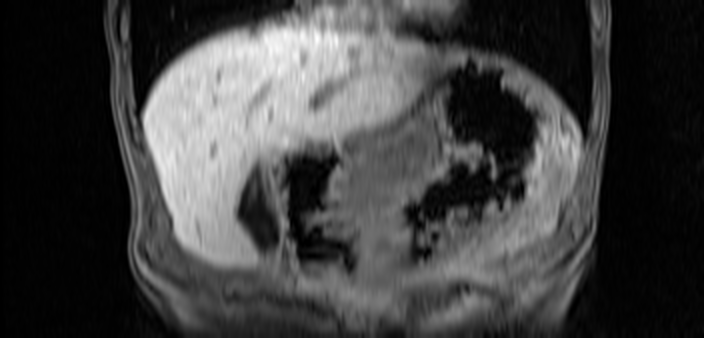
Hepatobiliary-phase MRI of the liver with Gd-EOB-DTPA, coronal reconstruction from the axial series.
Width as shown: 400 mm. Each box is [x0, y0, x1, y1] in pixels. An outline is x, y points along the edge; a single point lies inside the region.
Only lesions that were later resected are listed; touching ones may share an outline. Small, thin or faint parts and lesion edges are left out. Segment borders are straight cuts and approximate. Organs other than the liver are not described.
Segment II (left lateral section, superior): outline 348,37 351,42 414,42 425,54 425,72 431,77 419,85 414,100 328,99 336,80 348,67. Segment III (left lateral section, inferior) is seen at outline 327,100 412,100 413,104 403,105 393,120 383,120 380,126 357,126 342,142 326,142 323,147 321,142 312,141 312,122. Segment IV (left medial section): outline 290,22 292,26 310,26 313,32 340,32 347,37 347,67 313,117 307,151 289,152 280,163 259,163 258,133 244,122 258,85 276,72 280,59 290,51. Segment V (right anterior section, inferior) is seen at outline 146,132 257,133 259,157 256,163 249,165 239,199 233,207 235,225 247,233 253,244 256,268 221,268 218,263 203,263 192,252 184,252 174,230 164,186 146,146. Segment VIII (right anterior section, superior) occupies outline 269,21 289,22 289,51 279,59 275,72 257,85 255,98 247,107 249,114 243,125 255,131 144,130 140,114 144,101 154,80 177,53 201,37 220,32 223,26 267,26. The lesion lies at outline 251,26 260,26 261,27 261,40 260,41 253,41 252,38 248,35, lying in segment VIII, measuring 10 mm on this slice, hypointense to the surrounding liver.